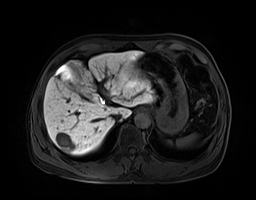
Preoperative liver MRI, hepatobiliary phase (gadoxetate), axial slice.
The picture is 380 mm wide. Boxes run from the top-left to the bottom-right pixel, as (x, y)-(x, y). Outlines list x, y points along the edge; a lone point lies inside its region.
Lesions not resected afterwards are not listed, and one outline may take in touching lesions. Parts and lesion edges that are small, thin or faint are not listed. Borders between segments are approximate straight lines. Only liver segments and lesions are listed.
Segment I is seen at (110, 106)-(131, 118). Segment III: (89, 51)-(153, 107). Segment IV: outline (76, 61) (79, 62) (81, 64) (81, 66) (87, 70) (89, 69) (89, 66) (94, 73) (94, 89) (98, 95) (98, 101) (101, 106) (55, 78) (68, 86) (70, 86) (72, 81) (79, 75) (79, 68) (74, 63). Segment VII occupies outline (107, 117) (110, 117) (113, 120) (113, 123) (104, 135) (99, 145) (94, 149) (81, 154) (72, 153) (57, 145) (50, 137) (47, 128). Segment VIII lies at outline (52, 77) (82, 95) (82, 97) (85, 100) (90, 100) (110, 112) (109, 115) (106, 117) (96, 119) (90, 119) (58, 126) (47, 127) (44, 118) (44, 97) (47, 84). Hepatic lesion: (56, 132)-(77, 150), lying in segment VII, longest diameter 37 mm here, darker than the surrounding parenchyma.